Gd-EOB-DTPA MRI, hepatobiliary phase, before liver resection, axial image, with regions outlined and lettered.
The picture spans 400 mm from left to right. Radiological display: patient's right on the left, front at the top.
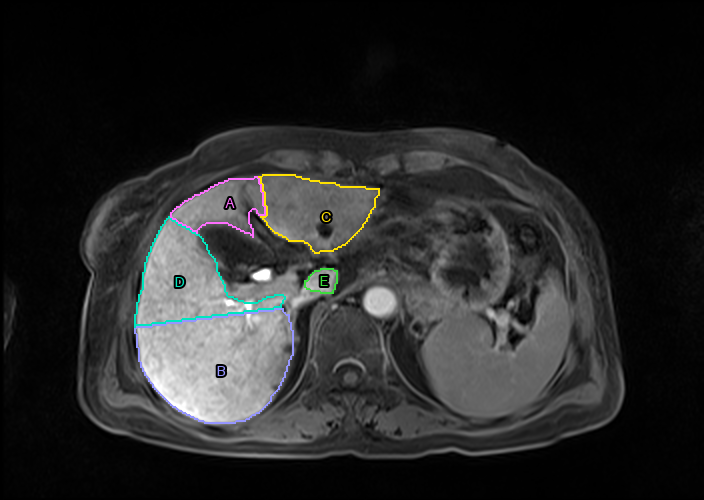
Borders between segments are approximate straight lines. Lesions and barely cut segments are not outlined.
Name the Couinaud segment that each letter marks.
A: Couinaud segment IV
B: Couinaud segment VI
C: Couinaud segment III
D: Couinaud segment V
E: Couinaud segment I